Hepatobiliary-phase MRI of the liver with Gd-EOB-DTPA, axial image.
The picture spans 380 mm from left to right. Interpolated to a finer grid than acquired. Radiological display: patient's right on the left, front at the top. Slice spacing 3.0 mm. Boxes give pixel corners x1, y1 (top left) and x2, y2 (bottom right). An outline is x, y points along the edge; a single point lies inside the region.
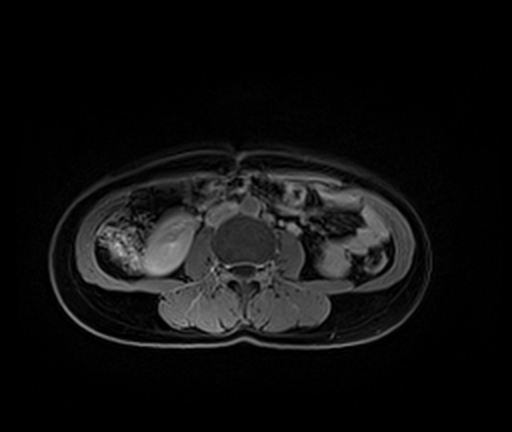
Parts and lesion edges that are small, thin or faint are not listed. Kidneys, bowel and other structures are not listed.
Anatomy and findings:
- Right paraspinal muscle group: x1=158 y1=286 x2=237 y2=333
- Left paraspinal muscle group: x1=250 y1=290 x2=331 y2=329